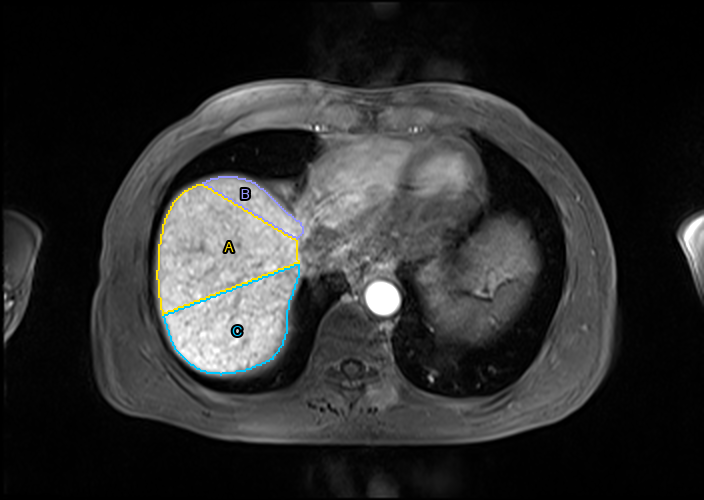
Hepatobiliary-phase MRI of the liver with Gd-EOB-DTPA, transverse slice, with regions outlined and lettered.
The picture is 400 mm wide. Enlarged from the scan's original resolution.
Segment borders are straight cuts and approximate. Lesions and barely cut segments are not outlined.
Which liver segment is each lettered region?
A: segment VIII (right anterior section, superior)
B: segment IV (left medial section)
C: segment VII (right posterior section, superior)